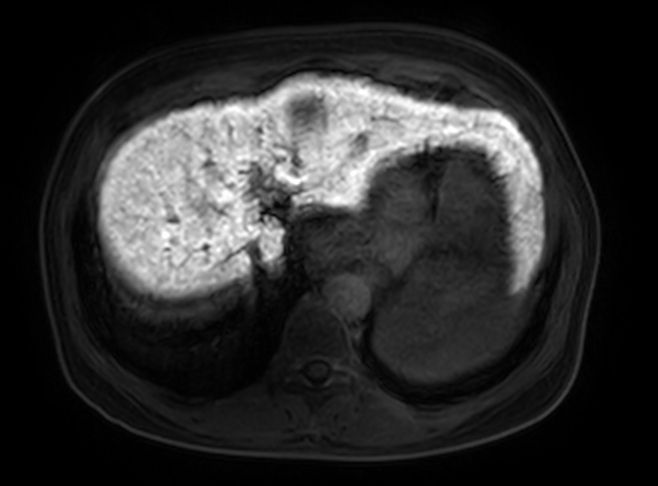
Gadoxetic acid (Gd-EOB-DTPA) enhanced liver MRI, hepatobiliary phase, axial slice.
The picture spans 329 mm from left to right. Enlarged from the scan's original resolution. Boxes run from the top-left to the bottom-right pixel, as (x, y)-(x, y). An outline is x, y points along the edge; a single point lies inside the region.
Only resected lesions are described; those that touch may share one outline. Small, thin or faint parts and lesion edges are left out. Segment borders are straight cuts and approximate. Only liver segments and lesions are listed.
Segment 1 is seen at outline (264, 216) (277, 218) (279, 220) (279, 225) (285, 228) (281, 255) (275, 261) (270, 261) (269, 263) (266, 263) (262, 259) (262, 252) (256, 245) (258, 226) (260, 225) (260, 220). Segment 2 lies at outline (300, 74) (369, 80) (509, 118) (541, 178) (543, 251) (531, 279) (510, 293) (508, 198) (494, 164) (475, 149) (390, 157) (375, 168) (357, 211) (294, 205) (283, 185) (256, 175) (238, 100) (259, 100). Segment 4 lies at outline (236, 100) (255, 172) (249, 176) (249, 191) (265, 214) (255, 235) (167, 169) (124, 143) (136, 132) (168, 116). Segment 7 is seen at outline (240, 250) (245, 250) (245, 253) (249, 254) (251, 269) (245, 275) (232, 279) (227, 285) (191, 299) (162, 299) (146, 295) (132, 287) (120, 275) (174, 264) (209, 260) (220, 256) (231, 256). Segment 8: outline (122, 144) (167, 170) (251, 232) (255, 239) (231, 255) (118, 273) (108, 263) (100, 241) (100, 190) (110, 160). The hepatic lesion lies at outline (298, 94) (311, 94) (321, 102) (323, 113) (315, 123) (300, 125) (292, 117) (292, 102), lying in segment 2, measuring 17 mm on this slice, hypointense to the surrounding liver.